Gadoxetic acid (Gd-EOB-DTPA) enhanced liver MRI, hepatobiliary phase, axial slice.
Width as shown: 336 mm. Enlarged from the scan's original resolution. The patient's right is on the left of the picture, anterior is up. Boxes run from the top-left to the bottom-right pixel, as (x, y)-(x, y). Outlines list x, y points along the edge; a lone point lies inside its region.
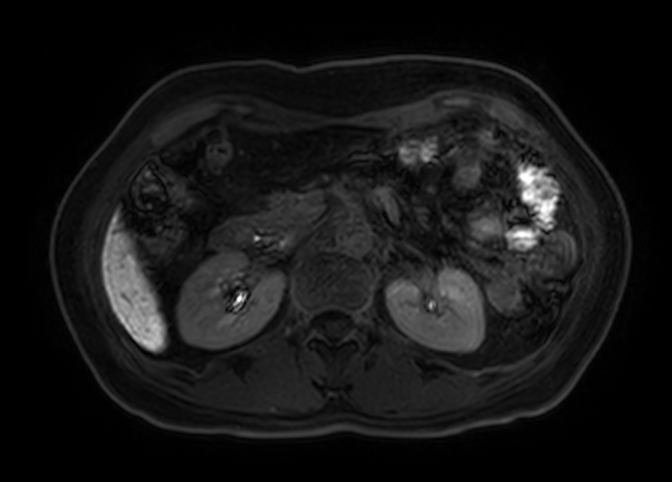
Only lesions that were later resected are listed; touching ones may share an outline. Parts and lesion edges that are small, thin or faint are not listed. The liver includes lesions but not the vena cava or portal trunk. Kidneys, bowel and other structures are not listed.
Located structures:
- Liver: outline (114, 218) (123, 224) (127, 232) (141, 266) (143, 283) (155, 302) (155, 311) (161, 320) (163, 341) (157, 349) (142, 345) (128, 331) (110, 301) (104, 281) (102, 254)
No lesion that was later resected is cut by this slice.